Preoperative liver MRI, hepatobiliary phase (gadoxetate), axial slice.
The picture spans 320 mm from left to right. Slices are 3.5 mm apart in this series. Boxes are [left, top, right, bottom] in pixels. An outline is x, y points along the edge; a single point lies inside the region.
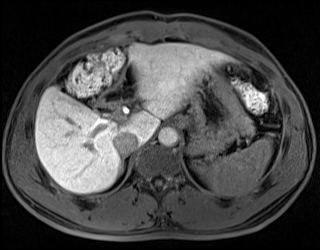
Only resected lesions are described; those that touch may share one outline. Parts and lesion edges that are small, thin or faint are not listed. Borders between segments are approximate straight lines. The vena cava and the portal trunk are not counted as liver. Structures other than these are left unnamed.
{"liver": "box [35, 87, 119, 192] and outline 136,43 145,45 163,43 190,44 219,52 228,58 226,60 213,63 208,68 203,70 193,80 179,104 169,114 159,119 159,123 151,136 141,144 139,144 134,134 121,130 132,116 146,110 145,100 139,93 136,69 129,58 129,48", "spleen": "[203, 138, 271, 194]"}
No lesion that was later resected is cut by this slice.